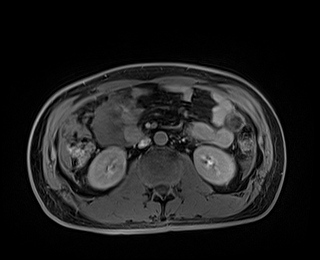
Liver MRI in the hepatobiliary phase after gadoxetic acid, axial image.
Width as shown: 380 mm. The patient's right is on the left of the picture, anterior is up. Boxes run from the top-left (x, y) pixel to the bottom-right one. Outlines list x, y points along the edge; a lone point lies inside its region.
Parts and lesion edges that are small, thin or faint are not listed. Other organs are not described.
The right paraspinal muscle group is seen at (84, 198) to (158, 223). The left paraspinal muscle group is seen at (167, 195) to (245, 218).